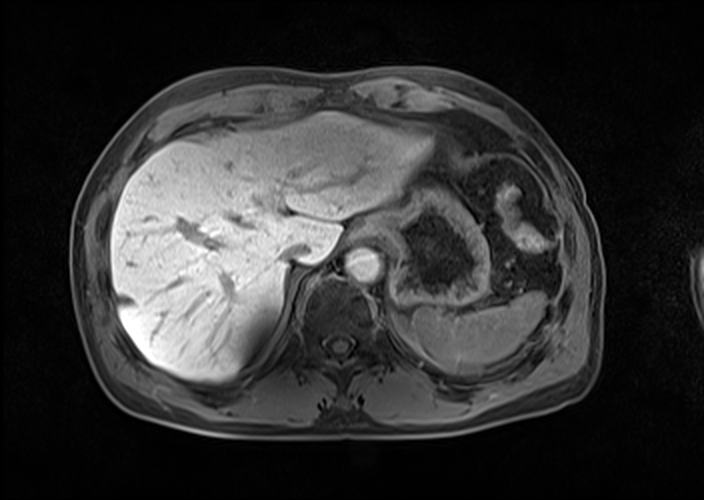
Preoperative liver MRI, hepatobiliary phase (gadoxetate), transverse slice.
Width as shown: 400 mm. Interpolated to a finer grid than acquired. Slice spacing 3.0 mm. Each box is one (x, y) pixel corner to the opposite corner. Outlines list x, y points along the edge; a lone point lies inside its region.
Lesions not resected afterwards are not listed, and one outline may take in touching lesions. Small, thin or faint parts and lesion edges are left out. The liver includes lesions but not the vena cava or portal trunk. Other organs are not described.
{"liver": "outline 322,110 402,132 429,132 437,139 395,199 339,220 343,229 327,257 302,263 298,256 307,256 310,248 297,243 287,248 283,307 269,331 251,338 233,377 196,383 158,369 126,331 112,287 110,224 132,172 154,152 198,134 265,130", "spleen": "outline 522,296 543,298 543,313 539,314 535,327 524,333 507,353 490,357 489,361 442,361 424,347 414,329 414,314 418,308 437,308 450,320 463,322 491,312 492,308 511,306"}
This slice passes through no resected lesion.